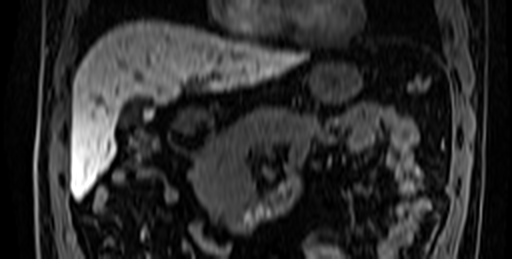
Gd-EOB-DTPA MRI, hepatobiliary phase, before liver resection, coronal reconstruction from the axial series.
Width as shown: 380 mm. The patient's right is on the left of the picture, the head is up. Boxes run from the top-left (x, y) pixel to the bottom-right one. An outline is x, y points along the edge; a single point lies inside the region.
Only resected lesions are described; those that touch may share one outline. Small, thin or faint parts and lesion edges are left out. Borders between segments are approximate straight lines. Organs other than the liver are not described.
Segment II occupies outline 217,36 220,40 244,40 247,45 261,45 263,49 281,49 283,53 307,55 298,64 292,64 284,72 269,76 266,80 207,80 206,74 214,59 214,41. Segment III occupies outline 208,81 255,81 255,83 254,84 237,84 234,88 209,88. Segment IV occupies outline 145,20 188,24 198,32 210,32 215,37 213,59 205,76 187,80 177,95 165,104 158,104 148,96 146,82 142,79 146,75 146,69 142,67. Segment V is seen at outline 73,97 127,97 117,114 113,130 115,152 81,197 74,197 72,193. Segment VIII occupies outline 131,20 143,21 145,39 141,45 141,67 145,69 145,75 141,79 145,82 147,96 74,96 76,74 92,45 119,24 129,24.
This slice passes through no resected lesion.